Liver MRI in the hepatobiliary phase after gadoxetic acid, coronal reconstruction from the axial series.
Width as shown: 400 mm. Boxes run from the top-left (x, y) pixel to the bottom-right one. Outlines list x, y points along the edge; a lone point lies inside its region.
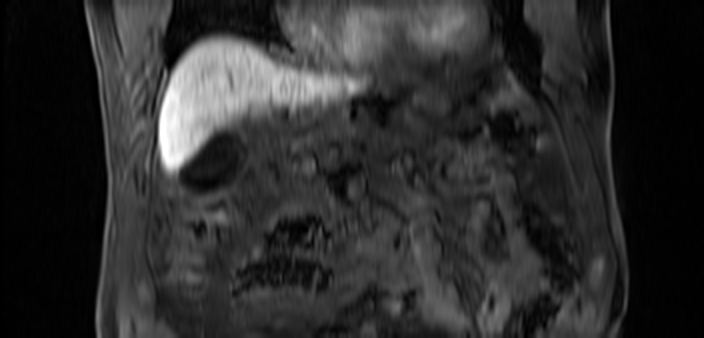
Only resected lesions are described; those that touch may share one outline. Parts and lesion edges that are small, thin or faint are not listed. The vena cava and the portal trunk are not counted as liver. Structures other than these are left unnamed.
Liver: outline 207,37 234,37 237,42 250,42 273,63 282,63 285,69 300,69 303,74 362,74 365,88 360,94 349,94 346,99 329,99 326,105 279,105 266,115 229,120 226,126 217,126 205,136 195,151 176,168 167,168 160,146 160,122 170,80 184,54.
No lesion that was later resected is cut by this slice.